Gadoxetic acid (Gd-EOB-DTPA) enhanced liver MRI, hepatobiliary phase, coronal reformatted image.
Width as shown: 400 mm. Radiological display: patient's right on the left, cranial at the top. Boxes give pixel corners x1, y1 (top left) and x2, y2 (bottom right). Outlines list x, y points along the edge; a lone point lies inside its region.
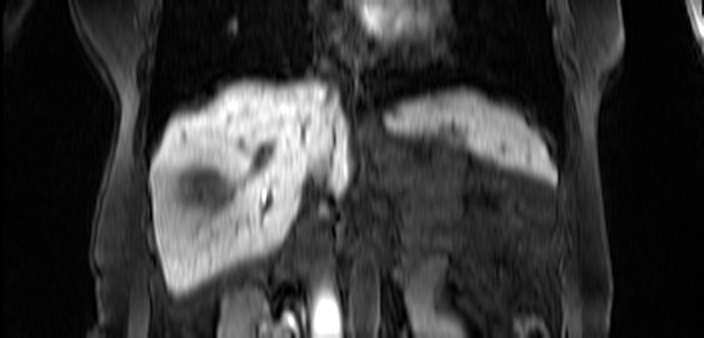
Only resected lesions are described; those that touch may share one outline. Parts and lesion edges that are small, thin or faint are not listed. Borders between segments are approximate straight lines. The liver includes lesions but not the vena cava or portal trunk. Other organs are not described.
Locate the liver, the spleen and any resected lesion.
The liver lies at box x1=150 y1=85 x2=351 y2=295 and outline 457,90 470,90 491,106 508,106 526,121 545,143 547,157 557,170 555,183 501,168 488,157 457,147 432,131 392,130 388,117 398,116 411,100 442,100. The spleen is seen at x1=506 y1=174 x2=557 y2=237. The hepatic lesion occupies x1=172 y1=164 x2=233 y2=216, in Couinaud segment VI, extending into Couinaud segment VII, 36 mm across on this slice, hypointense relative to the liver.